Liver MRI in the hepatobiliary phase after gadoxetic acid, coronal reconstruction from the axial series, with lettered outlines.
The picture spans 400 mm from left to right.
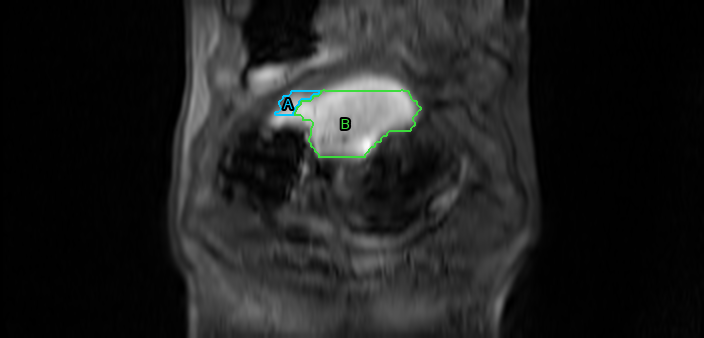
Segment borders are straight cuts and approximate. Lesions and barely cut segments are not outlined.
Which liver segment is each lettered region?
A: Couinaud segment IV
B: Couinaud segment III